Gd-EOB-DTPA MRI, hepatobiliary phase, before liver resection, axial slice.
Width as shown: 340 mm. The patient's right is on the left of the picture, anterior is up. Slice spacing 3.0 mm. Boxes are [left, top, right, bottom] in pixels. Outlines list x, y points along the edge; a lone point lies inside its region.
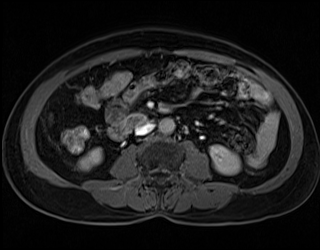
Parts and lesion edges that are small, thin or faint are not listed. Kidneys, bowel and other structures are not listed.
The right back muscle group (paraspinal) occupies outline 127,186 151,191 153,193 154,205 143,210 138,210 130,207 127,203 122,206 112,206 101,203 93,196 93,192 97,189 117,192 124,190. The left back muscle group (paraspinal) is seen at outline 199,185 204,185 209,193 229,190 231,196 225,202 208,208 198,208 192,203 184,211 174,211 174,206 168,209 164,205 166,193 170,188 178,187 187,192 196,190.